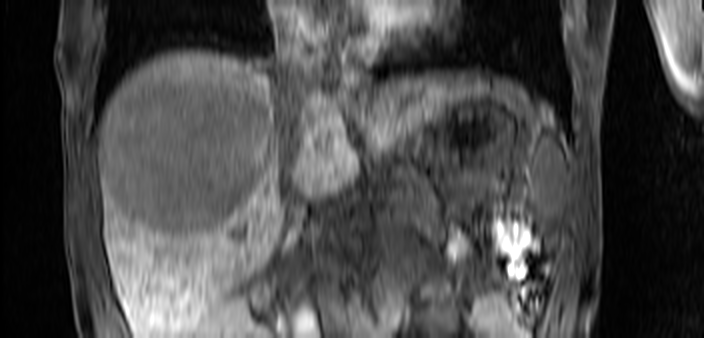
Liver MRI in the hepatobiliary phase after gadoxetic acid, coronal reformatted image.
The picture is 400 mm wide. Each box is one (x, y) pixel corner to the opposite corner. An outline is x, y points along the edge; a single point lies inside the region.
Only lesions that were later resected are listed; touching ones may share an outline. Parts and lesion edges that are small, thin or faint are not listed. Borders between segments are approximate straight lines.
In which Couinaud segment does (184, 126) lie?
Segment VII (right posterior section, superior).
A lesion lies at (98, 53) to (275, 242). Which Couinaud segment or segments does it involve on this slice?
Segment VII, partly also segment VI.
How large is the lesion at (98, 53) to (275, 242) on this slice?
About 113 mm.
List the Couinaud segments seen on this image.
Segments I, II, V, VI, VII and VIII.
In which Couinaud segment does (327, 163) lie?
Segment I (caudate lobe).
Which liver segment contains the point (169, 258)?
Segment VI (right posterior section, inferior).
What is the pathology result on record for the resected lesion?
Hepatocellular carcinoma.